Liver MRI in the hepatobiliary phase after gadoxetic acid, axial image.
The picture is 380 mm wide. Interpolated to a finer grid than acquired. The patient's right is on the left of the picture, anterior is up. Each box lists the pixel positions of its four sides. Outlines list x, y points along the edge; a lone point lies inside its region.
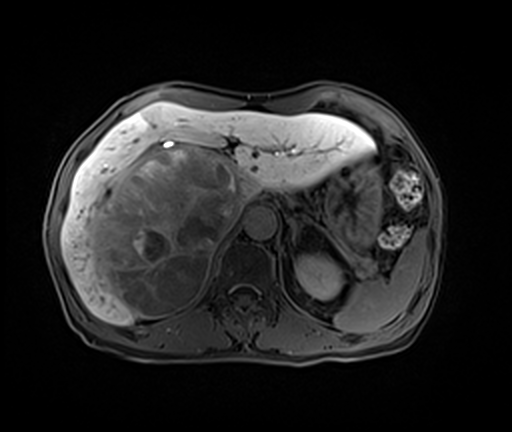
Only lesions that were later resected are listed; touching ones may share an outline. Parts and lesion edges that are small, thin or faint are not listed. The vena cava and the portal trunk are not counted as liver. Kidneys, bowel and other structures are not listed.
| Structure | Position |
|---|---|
| liver | outline (158, 100) (194, 110) (259, 110) (280, 116) (337, 114) (357, 124) (377, 151) (371, 157) (348, 159) (309, 185) (260, 185) (211, 252) (201, 297) (163, 317) (136, 317) (116, 325) (94, 313) (82, 299) (60, 249) (60, 222) (82, 162) (130, 114) |
| spleen | outline (420, 228) (425, 230) (425, 251) (419, 277) (403, 307) (389, 321) (367, 331) (340, 331) (334, 325) (334, 318) (346, 307) (358, 286) (364, 282) (389, 282) (398, 260) |
| hepatic lesion | left=94, top=146, right=241, bottom=319; measuring 137 mm on this slice; hypointense to the surrounding liver |